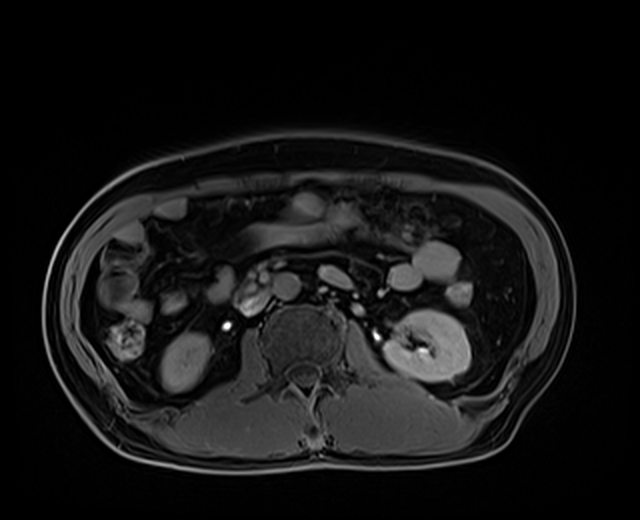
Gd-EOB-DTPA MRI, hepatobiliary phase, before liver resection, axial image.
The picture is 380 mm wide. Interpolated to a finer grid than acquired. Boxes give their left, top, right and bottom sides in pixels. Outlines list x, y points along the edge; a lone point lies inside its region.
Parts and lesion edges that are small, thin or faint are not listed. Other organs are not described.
{"right paraspinal muscle group": "left=176, top=398, right=303, bottom=457", "left paraspinal muscle group": "left=318, top=386, right=457, bottom=453"}